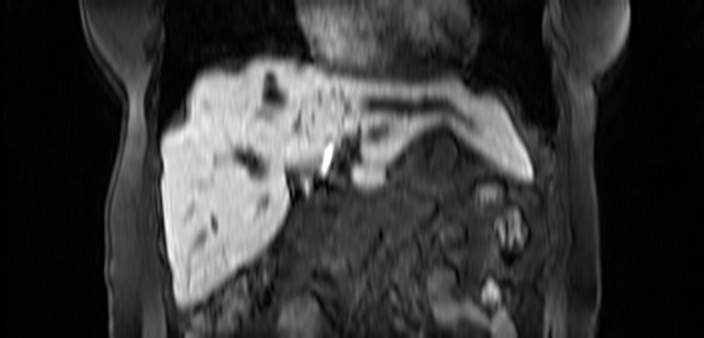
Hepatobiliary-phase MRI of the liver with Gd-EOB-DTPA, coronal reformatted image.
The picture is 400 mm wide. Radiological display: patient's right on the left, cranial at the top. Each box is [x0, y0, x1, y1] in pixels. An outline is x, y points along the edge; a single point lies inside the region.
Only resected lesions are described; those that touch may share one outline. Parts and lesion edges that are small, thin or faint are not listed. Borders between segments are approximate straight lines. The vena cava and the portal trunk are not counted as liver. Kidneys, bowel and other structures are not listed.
{"liver": "outline 255,58 361,85 490,95 517,128 533,183 495,168 452,126 431,126 385,165 380,189 359,189 360,133 347,131 315,159 320,168 285,170 287,204 263,252 181,311 160,220 158,143 197,79"}
This slice passes through no resected lesion.